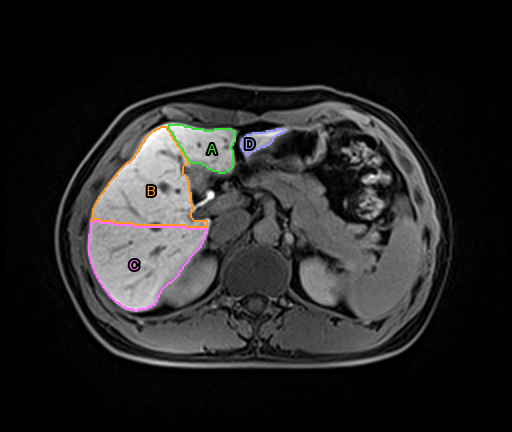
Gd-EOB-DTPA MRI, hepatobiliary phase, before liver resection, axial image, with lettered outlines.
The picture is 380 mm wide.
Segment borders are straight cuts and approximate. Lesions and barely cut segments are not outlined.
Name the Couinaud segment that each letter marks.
A: segment IV
B: segment V
C: segment VI
D: segment III